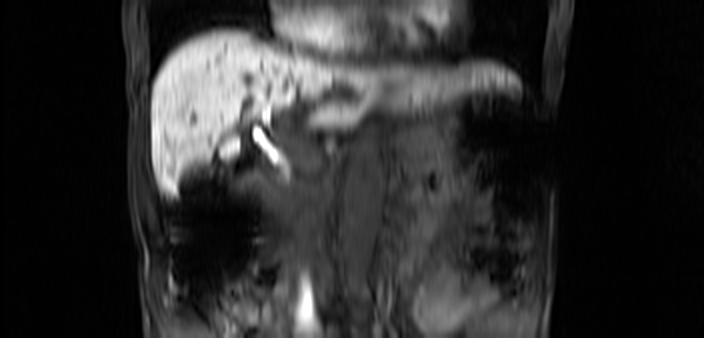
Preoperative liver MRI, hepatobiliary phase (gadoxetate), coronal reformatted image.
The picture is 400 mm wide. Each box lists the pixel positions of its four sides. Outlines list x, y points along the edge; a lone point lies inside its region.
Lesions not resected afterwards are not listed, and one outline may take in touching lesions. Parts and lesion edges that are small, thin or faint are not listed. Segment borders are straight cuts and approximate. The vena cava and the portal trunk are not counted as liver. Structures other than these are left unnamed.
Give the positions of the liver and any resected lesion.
The liver is seen at outline (215, 26) (238, 26) (277, 53) (315, 63) (409, 69) (500, 63) (517, 75) (519, 88) (487, 83) (452, 105) (377, 110) (360, 131) (303, 131) (310, 112) (283, 110) (269, 117) (272, 126) (229, 126) (208, 163) (179, 175) (179, 194) (158, 194) (150, 85) (176, 48).